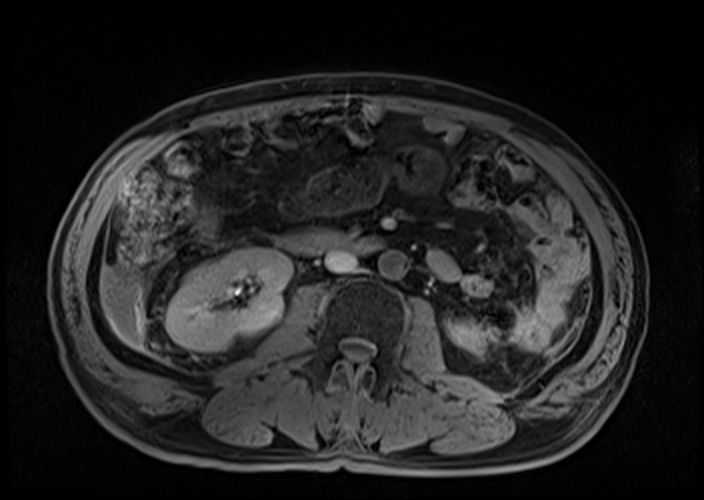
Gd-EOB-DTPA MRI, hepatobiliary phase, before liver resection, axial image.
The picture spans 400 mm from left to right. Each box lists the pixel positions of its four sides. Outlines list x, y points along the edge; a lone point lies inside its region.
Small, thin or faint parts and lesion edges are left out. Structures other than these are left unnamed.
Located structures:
- Right paraspinal muscle group (erector spinae): left=200, top=374, right=335, bottom=447
- Left paraspinal muscle group (erector spinae): left=356, top=394, right=511, bottom=453